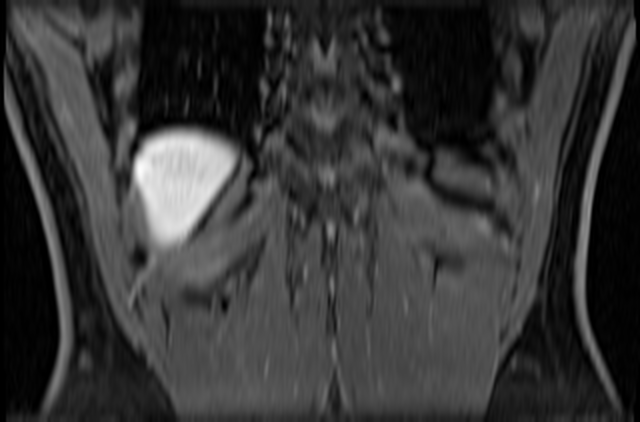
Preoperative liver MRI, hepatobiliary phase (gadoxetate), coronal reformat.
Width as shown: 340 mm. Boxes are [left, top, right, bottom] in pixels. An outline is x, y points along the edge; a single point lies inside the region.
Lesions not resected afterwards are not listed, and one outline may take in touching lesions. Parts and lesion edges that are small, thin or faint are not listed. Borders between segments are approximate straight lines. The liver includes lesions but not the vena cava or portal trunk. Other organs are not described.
The liver occupies outline 163,132 198,132 201,138 214,138 217,145 225,146 229,159 229,169 217,189 211,192 189,229 182,236 175,236 172,243 161,243 154,235 136,176 144,146 149,138 160,138.